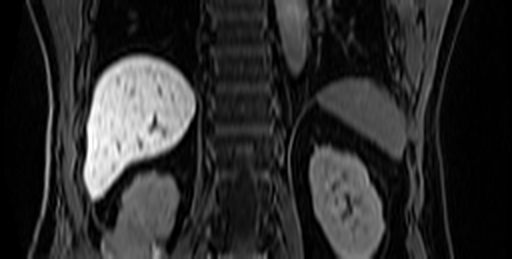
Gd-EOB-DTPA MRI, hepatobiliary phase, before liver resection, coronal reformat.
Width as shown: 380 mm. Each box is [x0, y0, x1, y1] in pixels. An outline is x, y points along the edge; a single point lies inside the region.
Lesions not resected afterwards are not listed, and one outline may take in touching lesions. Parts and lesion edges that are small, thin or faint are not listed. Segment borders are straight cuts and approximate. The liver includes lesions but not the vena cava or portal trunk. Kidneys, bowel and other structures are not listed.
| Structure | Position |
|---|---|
| liver | [84, 57, 193, 197] |
| spleen | outline 335,81 368,81 385,94 395,106 399,120 405,122 401,126 405,138 401,142 402,157 393,157 373,137 361,133 350,120 342,120 336,112 318,104 318,94 |